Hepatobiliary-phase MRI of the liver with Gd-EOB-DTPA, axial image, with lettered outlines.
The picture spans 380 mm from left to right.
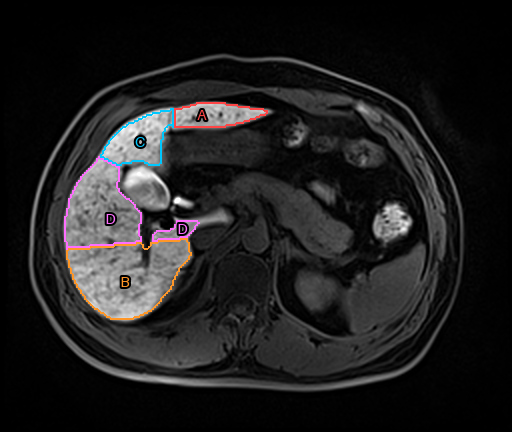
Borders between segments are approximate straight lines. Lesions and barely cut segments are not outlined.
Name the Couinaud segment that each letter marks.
A: S3
B: S6
C: S4
D: S5